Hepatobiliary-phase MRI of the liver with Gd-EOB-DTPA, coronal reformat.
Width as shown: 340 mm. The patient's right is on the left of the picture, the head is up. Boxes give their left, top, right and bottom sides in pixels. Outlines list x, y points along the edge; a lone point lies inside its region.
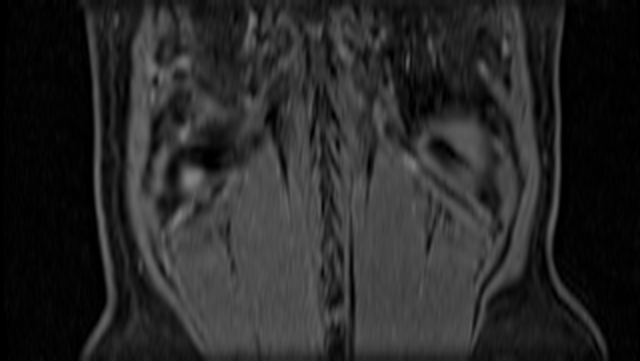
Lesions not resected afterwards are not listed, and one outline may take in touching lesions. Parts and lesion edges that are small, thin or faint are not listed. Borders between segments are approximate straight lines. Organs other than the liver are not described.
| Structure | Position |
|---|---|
| segment VI | (192, 174) |